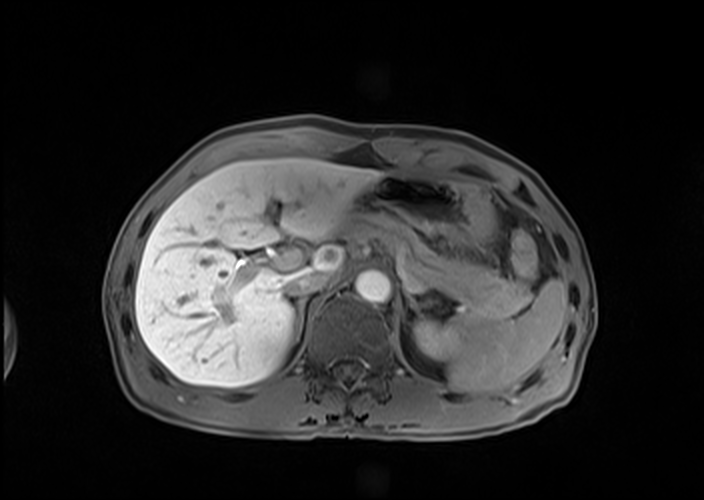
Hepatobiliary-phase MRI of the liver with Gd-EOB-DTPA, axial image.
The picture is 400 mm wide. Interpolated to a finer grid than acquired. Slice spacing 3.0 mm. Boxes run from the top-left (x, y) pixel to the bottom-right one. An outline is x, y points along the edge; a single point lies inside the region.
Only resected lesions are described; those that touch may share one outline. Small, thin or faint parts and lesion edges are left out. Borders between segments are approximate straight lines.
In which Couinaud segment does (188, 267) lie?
Segment 5.
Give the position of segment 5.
Outline 174,202 179,202 243,246 245,249 233,252 235,259 275,274 281,280 279,293 138,327 136,280 142,256 148,238.
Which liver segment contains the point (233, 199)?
Segment 4.
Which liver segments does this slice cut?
Segments 1, 3, 4, 5 and 6.
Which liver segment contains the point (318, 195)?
Segment 3.